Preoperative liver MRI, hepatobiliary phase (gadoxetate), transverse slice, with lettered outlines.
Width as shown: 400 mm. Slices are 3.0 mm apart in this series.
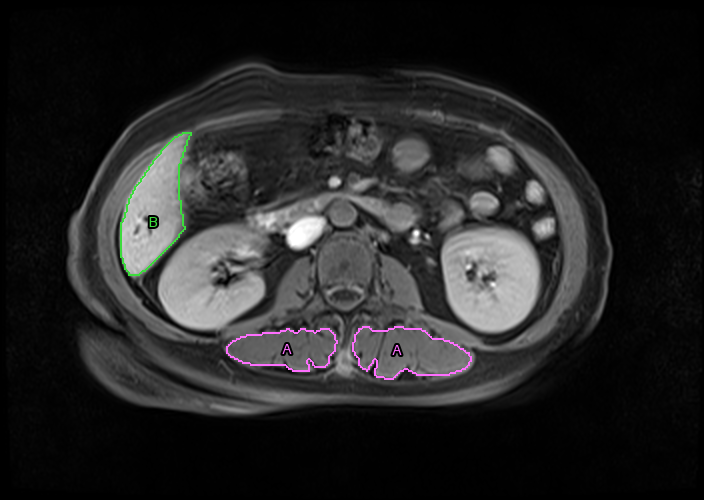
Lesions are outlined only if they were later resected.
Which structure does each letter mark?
A: back muscle group (paraspinal)
B: liver